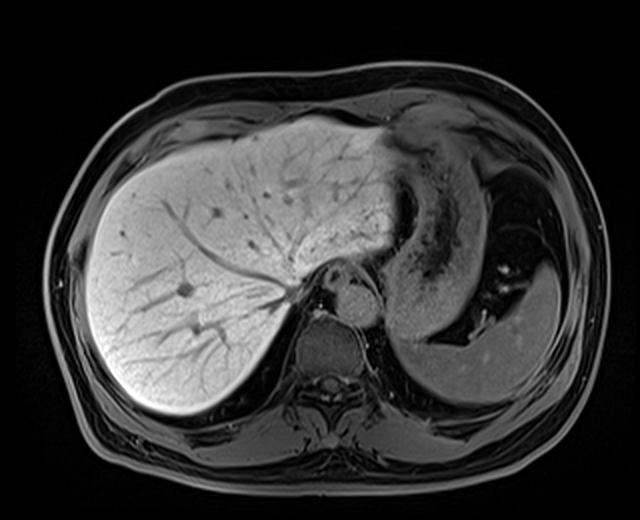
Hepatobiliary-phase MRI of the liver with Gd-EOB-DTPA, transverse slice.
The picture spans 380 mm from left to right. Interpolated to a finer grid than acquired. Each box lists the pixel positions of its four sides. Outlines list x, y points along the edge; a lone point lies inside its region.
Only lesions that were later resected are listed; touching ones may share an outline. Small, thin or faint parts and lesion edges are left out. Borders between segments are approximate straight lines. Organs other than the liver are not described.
Segment 2 is seen at outline (302, 118) (325, 118) (344, 126) (381, 130) (381, 143) (393, 154) (393, 165) (387, 176) (393, 213) (385, 247) (365, 255) (330, 257) (305, 275) (296, 277) (252, 136). Segment 4 is seen at outline (248, 136) (253, 138) (295, 272) (295, 277) (287, 283) (230, 261) (112, 197) (132, 176) (170, 154) (206, 142) (235, 142). Segment 7 is seen at outline (274, 302) (285, 304) (287, 309) (251, 371) (221, 399) (193, 413) (166, 413) (140, 403) (114, 377) (100, 351) (100, 348) (112, 344). Segment 8: outline (112, 198) (230, 262) (281, 282) (281, 297) (267, 305) (98, 347) (88, 319) (86, 274) (100, 218).
This slice passes through no resected lesion.